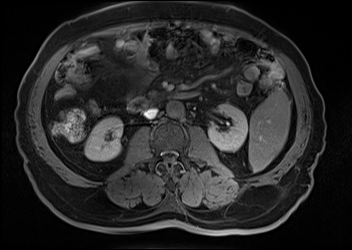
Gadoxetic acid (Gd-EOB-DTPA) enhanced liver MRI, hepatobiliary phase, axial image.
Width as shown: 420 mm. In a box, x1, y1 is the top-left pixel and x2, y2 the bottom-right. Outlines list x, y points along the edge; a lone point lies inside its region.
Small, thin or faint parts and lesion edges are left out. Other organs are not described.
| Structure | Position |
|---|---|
| spleen | outline 276,92 283,93 287,98 288,112 286,128 284,129 282,140 280,141 274,154 269,158 265,164 260,167 255,167 250,162 252,117 254,116 256,109 271,94 |
| right paraspinal muscle group (erector spinae) | outline 138,173 158,177 163,181 164,192 159,202 153,205 148,205 140,199 139,203 133,207 126,207 115,203 108,197 108,184 118,180 128,179 |
| left paraspinal muscle group (erector spinae) | outline 192,169 197,174 209,171 213,178 234,181 237,184 235,196 225,204 212,209 209,209 202,202 197,206 185,204 182,200 180,185 176,180 181,179 |